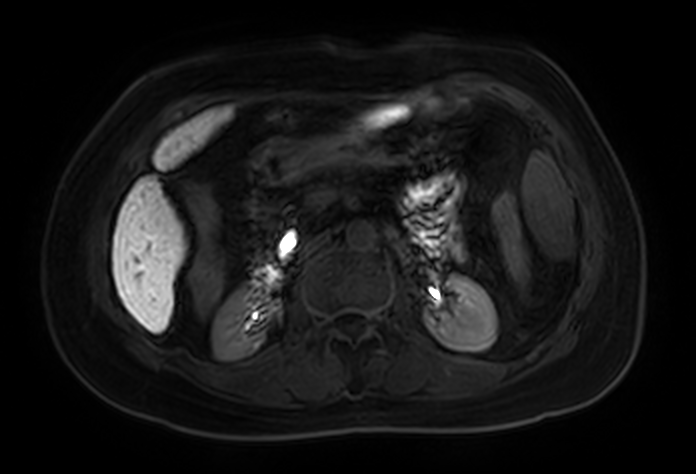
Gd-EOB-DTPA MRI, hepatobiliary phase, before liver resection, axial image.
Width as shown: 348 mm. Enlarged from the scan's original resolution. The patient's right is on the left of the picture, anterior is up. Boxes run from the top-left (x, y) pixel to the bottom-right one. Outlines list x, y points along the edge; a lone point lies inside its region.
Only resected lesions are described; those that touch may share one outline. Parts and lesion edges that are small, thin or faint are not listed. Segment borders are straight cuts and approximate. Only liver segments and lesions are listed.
{"segment III": "outline 388,104 405,104 409,108 409,115 403,121 381,127 370,127 364,121 364,116 368,112", "segment IV": "outline 222,104 233,106 231,115 221,125 218,125 201,145 167,169 160,169 154,165 154,152 172,132 187,124 198,114", "segment V": "outline 150,174 157,178 161,195 169,200 185,228 185,245 179,259 114,255 114,236 122,206 138,180", "segment VI": "outline 114,256 179,260 171,282 173,305 163,329 148,329 126,307 114,277"}
This slice passes through no resected lesion.